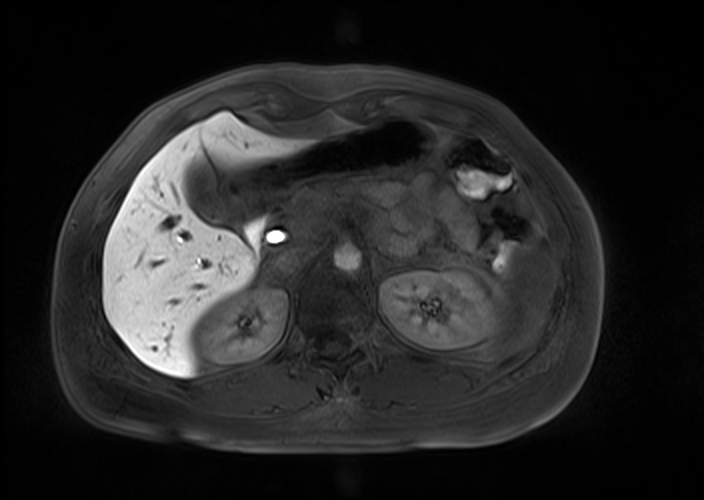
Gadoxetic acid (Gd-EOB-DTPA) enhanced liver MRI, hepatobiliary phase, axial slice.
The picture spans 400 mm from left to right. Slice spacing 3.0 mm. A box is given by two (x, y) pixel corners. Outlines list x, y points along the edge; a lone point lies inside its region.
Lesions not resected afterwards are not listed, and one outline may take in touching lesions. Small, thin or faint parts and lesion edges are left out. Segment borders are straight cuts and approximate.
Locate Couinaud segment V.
Outline (152, 156) (181, 178) (179, 189) (196, 218) (237, 234) (249, 246) (255, 269) (245, 283) (127, 313) (106, 315) (102, 303) (104, 244) (134, 176).
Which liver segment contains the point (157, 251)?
Couinaud segment V.
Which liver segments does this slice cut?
Couinaud segments III, IV, V and VI.
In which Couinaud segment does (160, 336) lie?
Couinaud segment VI.